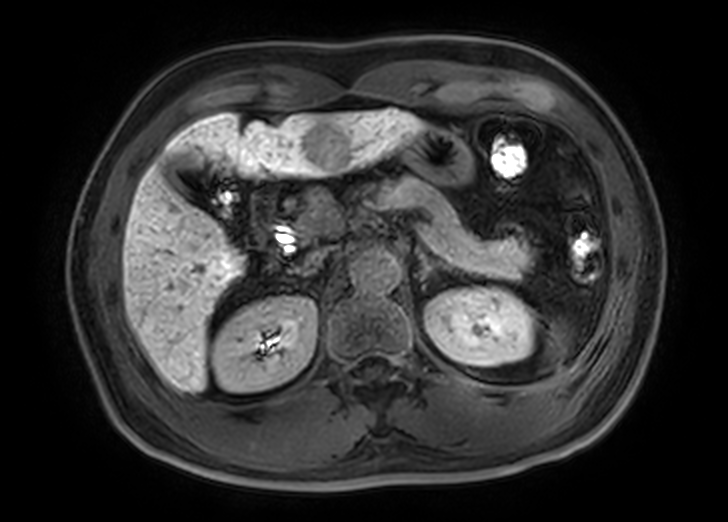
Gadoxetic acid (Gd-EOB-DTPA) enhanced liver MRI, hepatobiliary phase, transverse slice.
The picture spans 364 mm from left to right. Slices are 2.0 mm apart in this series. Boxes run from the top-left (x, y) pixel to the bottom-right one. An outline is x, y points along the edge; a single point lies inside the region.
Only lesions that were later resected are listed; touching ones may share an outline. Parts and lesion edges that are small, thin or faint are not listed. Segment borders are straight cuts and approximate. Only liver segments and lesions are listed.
Anatomy and findings:
- Segment 3: outline 386,108 411,114 419,122 419,129 379,157 343,171 325,175 278,173 256,165 244,149 244,130 256,122 275,128 298,114
- Segment 4: outline 218,114 235,116 237,131 243,138 243,149 247,157 257,166 253,171 246,171 225,155 216,157 202,151 199,147 188,147 179,151 168,149 170,142 178,134 196,122
- Segment 5: outline 152,166 159,168 163,181 186,204 209,216 221,228 235,256 235,269 124,279 126,224 136,190
- Segment 6: outline 212,270 235,270 235,275 219,292 205,320 205,383 201,389 188,391 174,385 156,367 130,323 124,280
- Lesion: outline 318,122 337,124 353,142 353,157 339,171 326,171 306,159 302,138; lying in segment 3; longest diameter 27 mm here; hypointense to the surrounding liver